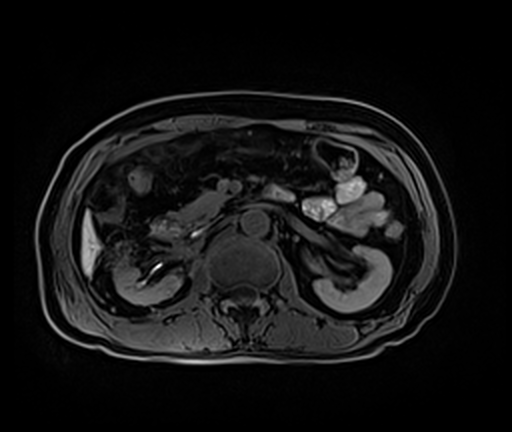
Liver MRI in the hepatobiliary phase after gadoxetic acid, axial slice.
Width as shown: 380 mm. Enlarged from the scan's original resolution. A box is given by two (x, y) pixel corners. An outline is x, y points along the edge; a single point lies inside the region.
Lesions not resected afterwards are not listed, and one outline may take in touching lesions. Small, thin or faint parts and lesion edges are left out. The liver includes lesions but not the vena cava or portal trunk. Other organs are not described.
{"liver": "outline (86, 214) (89, 214) (91, 227) (99, 246) (91, 266) (91, 273) (86, 273) (82, 265) (82, 228) (84, 227) (84, 216)", "right back muscle group (paraspinal)": "outline (206, 298) (211, 298) (217, 309) (224, 316) (231, 318) (239, 328) (239, 339) (227, 349) (152, 349) (128, 341) (116, 329) (118, 324) (147, 324) (173, 320) (193, 310)", "left back muscle group (paraspinal)": "outline (272, 294) (277, 294) (298, 314) (315, 318) (316, 324) (353, 326) (357, 330) (357, 339) (349, 347) (274, 347) (252, 341) (248, 337) (248, 324) (252, 318) (261, 318) (274, 311)"}